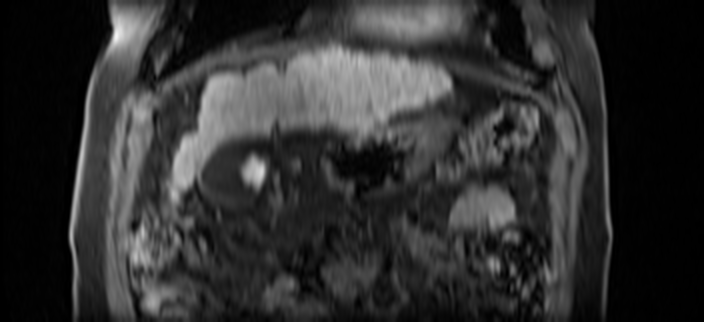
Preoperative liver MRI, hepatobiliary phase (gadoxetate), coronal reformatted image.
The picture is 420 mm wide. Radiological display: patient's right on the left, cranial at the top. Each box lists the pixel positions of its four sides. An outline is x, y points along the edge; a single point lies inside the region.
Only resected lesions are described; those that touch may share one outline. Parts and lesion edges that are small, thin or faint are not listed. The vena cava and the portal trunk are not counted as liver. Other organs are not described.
{"liver": "outline (311, 50) (410, 55) (410, 65) (442, 65) (451, 76) (451, 94) (426, 100) (416, 110) (399, 110) (372, 130) (279, 130) (276, 116) (268, 135) (227, 135) (197, 167) (179, 199) (171, 200) (166, 182) (174, 179) (174, 152) (185, 136) (196, 134) (210, 76) (225, 70) (242, 75) (287, 70) (297, 55)"}
No lesion that was later resected is cut by this slice.